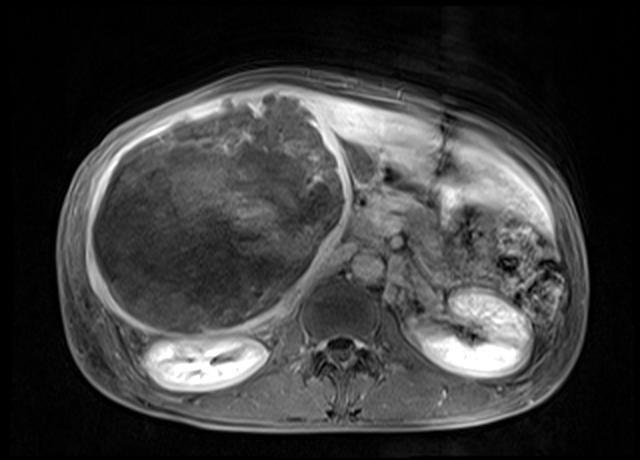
Liver MRI in the hepatobiliary phase after gadoxetic acid, transverse slice.
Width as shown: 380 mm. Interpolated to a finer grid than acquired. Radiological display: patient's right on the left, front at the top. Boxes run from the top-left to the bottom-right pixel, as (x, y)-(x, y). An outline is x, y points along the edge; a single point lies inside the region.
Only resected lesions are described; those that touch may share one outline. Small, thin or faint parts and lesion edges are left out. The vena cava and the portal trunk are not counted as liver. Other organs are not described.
Liver: outline (260, 84) (301, 84) (445, 130) (445, 137) (431, 150) (441, 167) (429, 181) (418, 183) (397, 161) (376, 157) (369, 147) (356, 145) (334, 131) (351, 174) (353, 205) (341, 245) (319, 277) (275, 321) (259, 329) (207, 341) (154, 337) (110, 311) (94, 295) (88, 279) (86, 238) (100, 174) (116, 150) (168, 112) and outline (464, 134) (485, 136) (535, 178) (561, 224) (561, 235) (546, 235) (521, 215) (493, 203) (462, 201) (444, 191) (442, 174) (448, 163) (448, 150). The right paraspinal musculature is seen at (286, 396). The left paraspinal musculature is seen at outline (394, 374) (455, 380) (470, 388) (481, 388) (489, 397) (483, 407) (469, 413) (362, 419) (352, 403) (352, 382) (361, 376) (371, 380) (376, 388) (381, 388). Focal liver lesion: outline (266, 92) (297, 96) (315, 118) (311, 125) (337, 158) (345, 188) (339, 223) (277, 307) (259, 317) (203, 335) (134, 321) (114, 301) (92, 257) (92, 224) (118, 158) (186, 114) (221, 114) (226, 98) (261, 116), 165 mm across on this slice, hypointense to the surrounding liver.